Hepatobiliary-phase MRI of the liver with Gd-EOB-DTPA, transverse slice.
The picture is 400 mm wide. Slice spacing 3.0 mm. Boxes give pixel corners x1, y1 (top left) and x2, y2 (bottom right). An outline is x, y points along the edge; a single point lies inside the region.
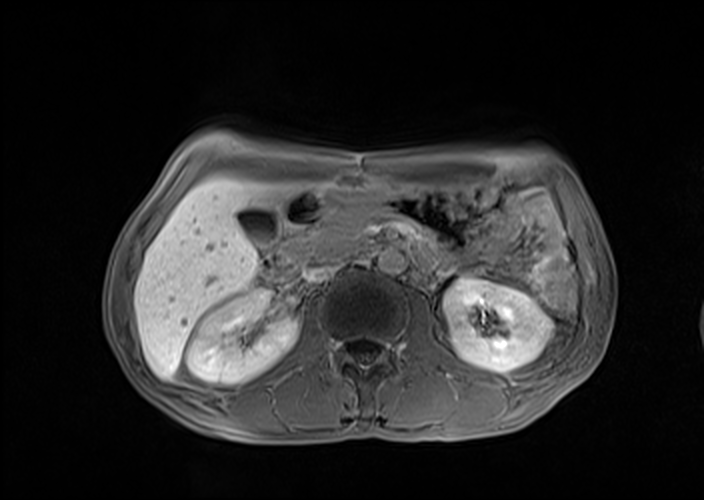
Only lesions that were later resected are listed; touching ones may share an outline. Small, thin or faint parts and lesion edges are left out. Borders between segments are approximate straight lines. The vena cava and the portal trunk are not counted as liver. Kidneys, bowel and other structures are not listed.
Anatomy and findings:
- Liver: outline 210,176 227,176 258,184 295,184 299,189 275,207 252,207 246,203 233,212 241,235 257,252 257,267 237,291 216,299 197,316 175,375 171,381 162,381 142,351 134,309 136,282 146,259 146,248 160,235 168,218 192,188
- Right paraspinal musculature: (310, 397)
- Left paraspinal musculature: (428, 394)